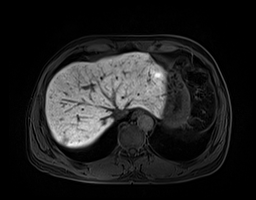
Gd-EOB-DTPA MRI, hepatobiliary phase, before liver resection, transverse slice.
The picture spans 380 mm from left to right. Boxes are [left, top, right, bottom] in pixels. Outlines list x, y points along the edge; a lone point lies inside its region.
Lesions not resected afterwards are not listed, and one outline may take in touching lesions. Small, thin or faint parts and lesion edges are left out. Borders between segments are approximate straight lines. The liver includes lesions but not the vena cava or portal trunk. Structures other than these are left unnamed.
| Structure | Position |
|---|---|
| liver | outline 132,52 147,54 164,72 164,104 161,115 157,116 141,106 119,108 116,105 109,110 110,114 108,116 112,120 111,123 88,144 68,146 58,141 54,137 48,124 45,111 47,89 56,74 75,62 92,63 103,58 |
| lesion | outline 64,136 67,137 67,138 68,139 68,141 67,142 67,143 66,143 65,144 62,143 62,142 61,141 61,139 62,138 62,137 63,137; lying in segment VII; measuring 13 mm on this slice; hypointense to the surrounding liver |